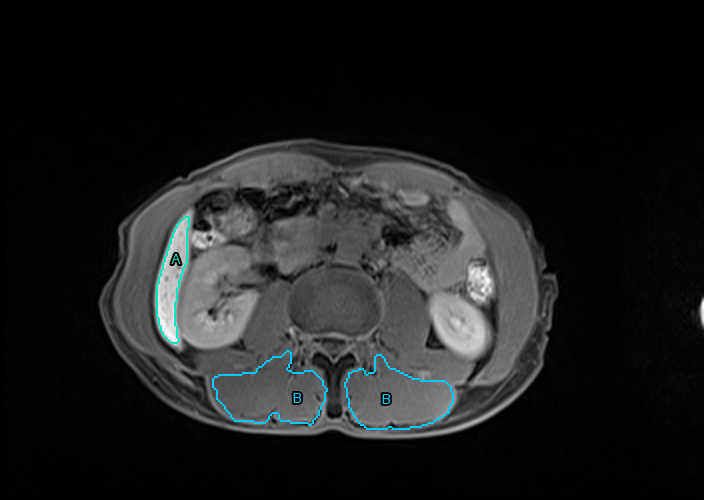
Hepatobiliary-phase MRI of the liver with Gd-EOB-DTPA, transverse slice, with regions outlined and lettered.
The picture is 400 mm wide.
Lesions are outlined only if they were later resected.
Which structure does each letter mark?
A: liver
B: paraspinal musculature